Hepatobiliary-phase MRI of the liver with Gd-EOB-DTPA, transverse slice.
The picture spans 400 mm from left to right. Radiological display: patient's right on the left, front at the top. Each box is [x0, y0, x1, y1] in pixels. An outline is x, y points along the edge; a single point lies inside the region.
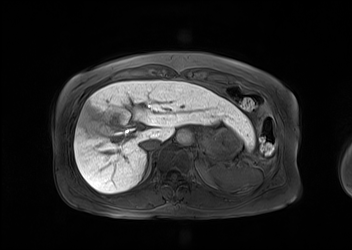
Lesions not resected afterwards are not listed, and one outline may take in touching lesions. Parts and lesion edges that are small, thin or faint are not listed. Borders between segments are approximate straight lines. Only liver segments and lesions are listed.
Anatomy and findings:
- Segment 1: [140, 127, 174, 140]
- Segment 3: outline 131,81 184,82 208,90 229,102 248,118 253,129 253,147 249,148 240,136 222,119 211,124 183,123 174,127 153,126 142,122 134,116 135,102 130,98 125,84 125,82
- Segment 4: outline 120,82 124,82 129,96 129,101 124,107 130,115 125,122 85,105 87,100 95,92 106,86
- Segment 7: [75, 147, 145, 192]
- Segment 8: outline 84,106 124,122 125,123 114,132 114,137 124,144 139,136 141,140 137,144 137,146 75,154 75,132 78,119
- Lesion: [109, 112, 122, 126]; located in segments 4 and 8; 19 mm across on this slice; hypointense relative to the liver